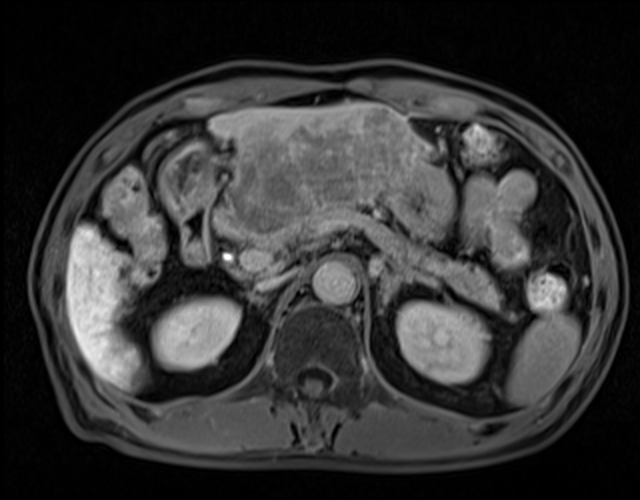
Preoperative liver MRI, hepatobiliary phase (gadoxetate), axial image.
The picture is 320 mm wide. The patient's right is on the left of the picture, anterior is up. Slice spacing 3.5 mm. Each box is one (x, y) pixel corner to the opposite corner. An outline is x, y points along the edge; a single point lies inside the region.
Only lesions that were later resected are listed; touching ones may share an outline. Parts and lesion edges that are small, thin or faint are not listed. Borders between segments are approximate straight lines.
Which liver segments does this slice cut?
Segments III, V and VI.
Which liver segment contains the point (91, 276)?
Segment V.
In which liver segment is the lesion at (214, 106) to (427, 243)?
Segment III.
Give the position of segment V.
(64, 224) to (119, 299).
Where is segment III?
(208, 102) to (427, 243).
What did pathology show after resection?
Hepatocellular carcinoma.